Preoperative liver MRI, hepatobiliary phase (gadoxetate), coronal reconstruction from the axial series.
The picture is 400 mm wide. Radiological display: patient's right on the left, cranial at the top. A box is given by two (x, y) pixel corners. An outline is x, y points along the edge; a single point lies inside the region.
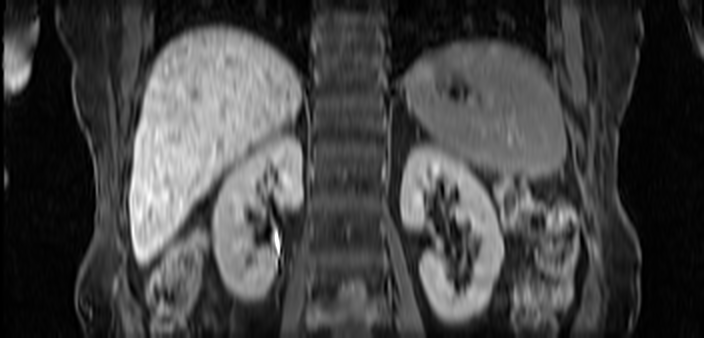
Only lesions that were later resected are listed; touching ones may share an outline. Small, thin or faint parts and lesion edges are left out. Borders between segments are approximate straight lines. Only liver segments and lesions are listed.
Couinaud segment VI is seen at outline (140, 116) (295, 116) (295, 120) (292, 126) (275, 131) (264, 142) (243, 152) (219, 173) (187, 212) (185, 220) (179, 223) (171, 241) (161, 244) (146, 268) (137, 268) (128, 202) (134, 133). Couinaud segment VII is seen at (140, 26)-(299, 115).
No resected lesion lies on this slice.